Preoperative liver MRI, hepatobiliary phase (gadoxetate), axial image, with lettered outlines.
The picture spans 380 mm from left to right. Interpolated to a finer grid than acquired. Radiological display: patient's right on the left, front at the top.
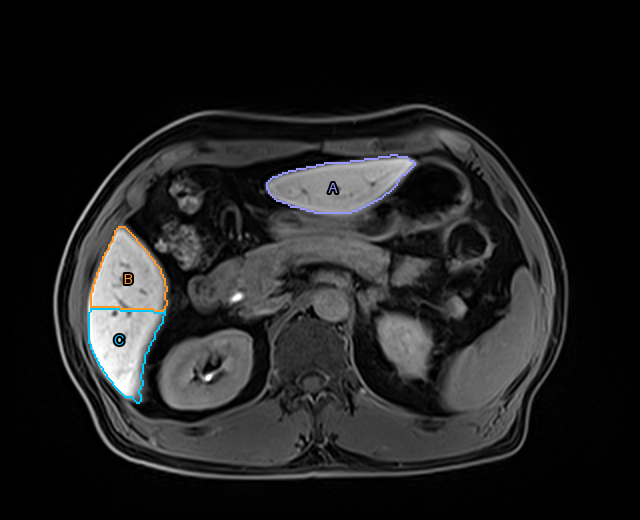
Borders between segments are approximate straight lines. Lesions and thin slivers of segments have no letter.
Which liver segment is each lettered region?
A: Couinaud segment III
B: Couinaud segment V
C: Couinaud segment VI